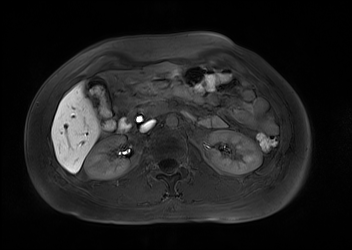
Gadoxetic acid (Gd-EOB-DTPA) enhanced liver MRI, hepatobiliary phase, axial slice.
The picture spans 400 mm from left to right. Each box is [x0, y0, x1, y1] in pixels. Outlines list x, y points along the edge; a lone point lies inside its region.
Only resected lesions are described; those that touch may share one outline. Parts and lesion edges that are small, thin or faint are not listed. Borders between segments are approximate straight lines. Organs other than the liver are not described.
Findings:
- Segment V: [51, 81, 98, 157]
- Segment VI: outline 87,150 88,150 88,151 85,155 80,167 75,172 68,170 61,164 57,158 58,157